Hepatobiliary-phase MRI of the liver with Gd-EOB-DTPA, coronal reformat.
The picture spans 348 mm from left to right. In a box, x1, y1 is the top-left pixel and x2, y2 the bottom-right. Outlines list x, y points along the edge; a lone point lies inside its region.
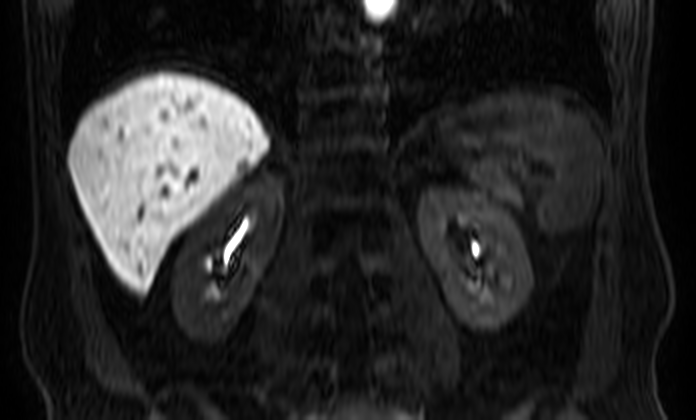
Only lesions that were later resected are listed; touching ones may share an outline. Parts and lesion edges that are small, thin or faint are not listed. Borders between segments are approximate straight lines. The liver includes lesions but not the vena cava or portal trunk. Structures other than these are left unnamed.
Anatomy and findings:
- Liver: x1=68 y1=72 x2=269 y2=295
- Spleen: outline 501,92 558,96 595,133 603,153 597,186 583,218 570,227 538,222 536,209 544,206 554,178 552,161 516,146 536,129 518,122 520,111 472,106
No lesion that was later resected is cut by this slice.